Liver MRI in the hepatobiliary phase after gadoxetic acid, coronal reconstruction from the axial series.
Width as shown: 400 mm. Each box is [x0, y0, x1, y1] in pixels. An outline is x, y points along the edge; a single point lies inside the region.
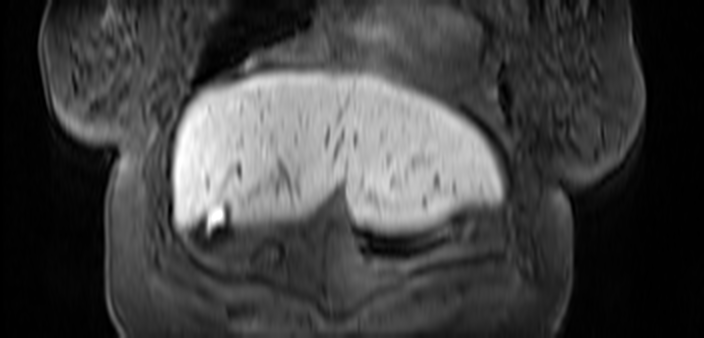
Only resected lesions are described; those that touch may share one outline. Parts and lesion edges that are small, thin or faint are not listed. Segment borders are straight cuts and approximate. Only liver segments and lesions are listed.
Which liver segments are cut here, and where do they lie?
Segment II: outline 369,79 388,79 397,90 416,90 419,95 440,100 443,106 454,106 468,121 474,121 486,132 491,142 347,142 348,122 358,109. Segment III occupies outline 348,143 491,143 497,149 499,167 503,170 505,199 500,205 469,205 466,210 449,210 440,226 427,226 424,231 375,231 372,226 359,226 348,215 344,199 346,186 338,172. Segment IV: outline 257,74 360,74 367,83 347,122 347,146 335,188 306,216 269,221 266,226 239,226 226,200 204,205 202,90 206,85 230,85 233,79 254,79. Segment V occupies outline 175,142 203,143 199,159 199,167 205,175 203,209 197,210 193,220 186,226 178,225 170,209 170,170. Segment VIII is seen at outline 201,90 201,125 203,128 201,141 177,142 176,122 186,114 184,107 188,104 188,101 193,95 198,95.
No resected lesion lies on this slice.